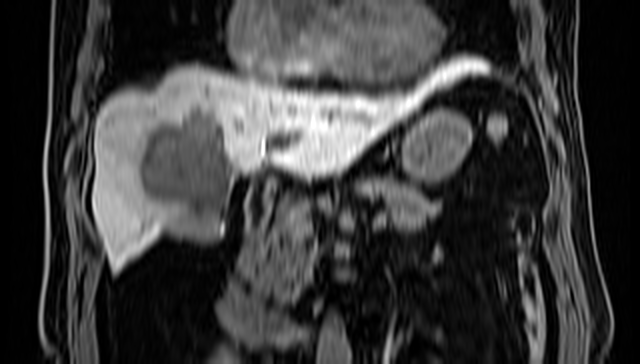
Hepatobiliary-phase MRI of the liver with Gd-EOB-DTPA, coronal reconstruction from the axial series.
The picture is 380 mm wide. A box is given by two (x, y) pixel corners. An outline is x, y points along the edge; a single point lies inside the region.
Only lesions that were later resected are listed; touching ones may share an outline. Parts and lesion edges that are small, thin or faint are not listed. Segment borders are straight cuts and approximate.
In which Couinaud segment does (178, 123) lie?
Segment VIII.
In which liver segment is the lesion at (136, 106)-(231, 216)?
Segments V and VIII.
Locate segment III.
Outline (287, 141) (373, 142) (373, 145) (367, 147) (362, 161) (355, 161) (346, 171) (337, 171) (334, 176) (289, 176) (280, 166) (274, 165) (272, 155) (272, 152) (282, 150) (280, 142).
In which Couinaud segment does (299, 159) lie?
Segment III.
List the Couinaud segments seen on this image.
Segments II, III, IV, V and VIII.
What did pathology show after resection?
Hepatocellular carcinoma.